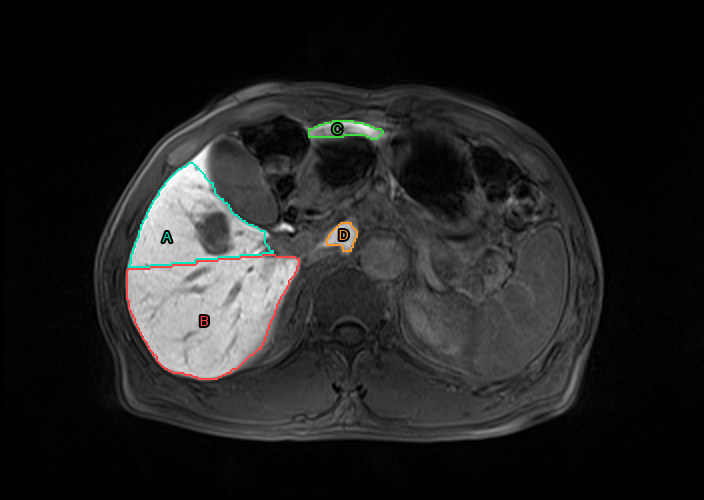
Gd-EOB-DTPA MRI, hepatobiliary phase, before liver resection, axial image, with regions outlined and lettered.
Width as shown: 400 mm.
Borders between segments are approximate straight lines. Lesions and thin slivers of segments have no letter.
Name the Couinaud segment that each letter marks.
A: segment V (right anterior section, inferior)
B: segment VI (right posterior section, inferior)
C: segment III (left lateral section, inferior)
D: segment I (caudate lobe)